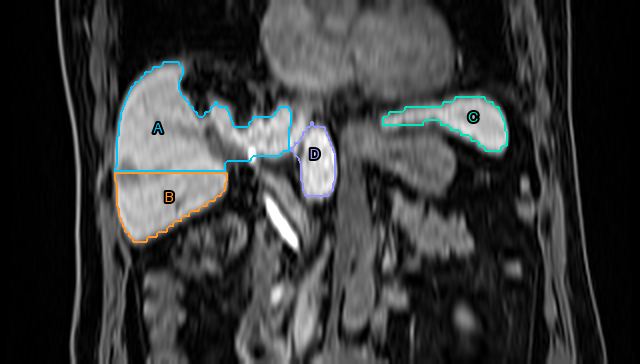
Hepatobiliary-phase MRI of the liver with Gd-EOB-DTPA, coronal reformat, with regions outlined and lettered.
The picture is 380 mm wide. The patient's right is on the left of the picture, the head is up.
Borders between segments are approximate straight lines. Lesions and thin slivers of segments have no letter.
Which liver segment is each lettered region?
A: segment VIII
B: segment V
C: segment II
D: segment I